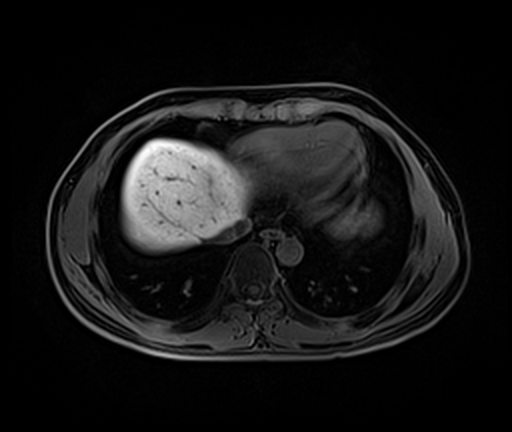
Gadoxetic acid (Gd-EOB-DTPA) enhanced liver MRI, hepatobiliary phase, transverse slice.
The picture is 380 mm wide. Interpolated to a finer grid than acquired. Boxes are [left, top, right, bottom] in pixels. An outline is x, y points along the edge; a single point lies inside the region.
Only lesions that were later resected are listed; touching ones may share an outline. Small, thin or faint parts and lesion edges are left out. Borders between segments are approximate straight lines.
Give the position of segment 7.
Outline 126,234 137,234 138,236 175,236 176,238 203,239 200,239 195,243 190,243 189,245 184,245 183,247 176,247 175,249 146,249 139,243 132,241.
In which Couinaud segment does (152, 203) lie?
Segment 8.
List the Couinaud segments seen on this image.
Segments 2, 4, 7 and 8.
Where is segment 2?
Outline 222,156 225,158 227,165 233,168 235,175 245,186 245,189 249,194 249,203 243,210 243,215 245,217 242,217 237,221 232,221 228,215 226,176 224,175 224,158.